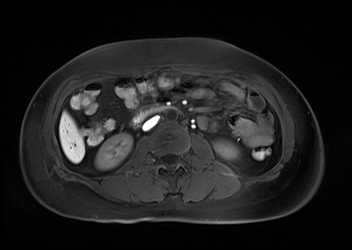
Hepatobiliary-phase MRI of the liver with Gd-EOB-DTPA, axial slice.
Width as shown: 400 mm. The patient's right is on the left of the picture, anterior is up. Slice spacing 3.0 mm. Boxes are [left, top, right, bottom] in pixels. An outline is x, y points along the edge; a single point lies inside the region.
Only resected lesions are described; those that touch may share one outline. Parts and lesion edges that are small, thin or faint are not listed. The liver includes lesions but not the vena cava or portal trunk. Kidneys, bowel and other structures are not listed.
The liver is seen at [59, 110, 84, 162]. The right back muscle group (paraspinal) lies at [103, 171, 168, 200]. Left back muscle group (paraspinal): [179, 171, 237, 201].
This slice passes through no resected lesion.